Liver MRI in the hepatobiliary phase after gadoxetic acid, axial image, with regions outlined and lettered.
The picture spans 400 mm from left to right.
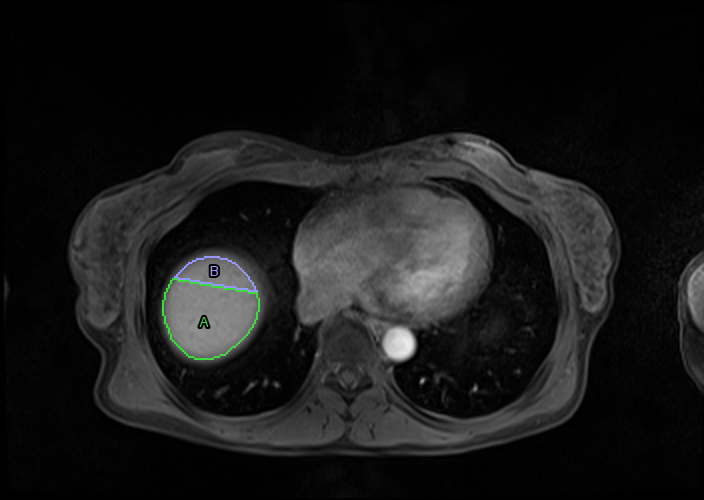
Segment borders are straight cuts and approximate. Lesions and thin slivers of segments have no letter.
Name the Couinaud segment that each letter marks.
A: Couinaud segment VIII
B: Couinaud segment IV